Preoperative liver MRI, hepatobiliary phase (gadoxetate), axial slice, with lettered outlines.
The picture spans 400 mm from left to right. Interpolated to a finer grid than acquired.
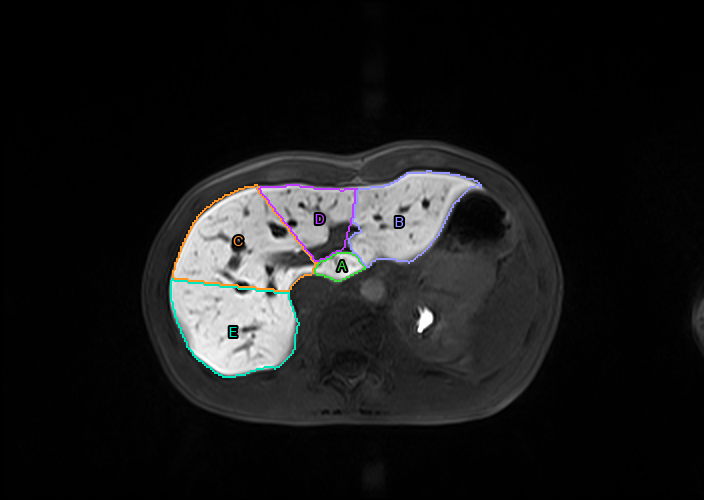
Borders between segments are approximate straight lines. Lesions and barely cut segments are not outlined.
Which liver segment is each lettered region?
A: S1
B: S2
C: S8
D: S4
E: S7